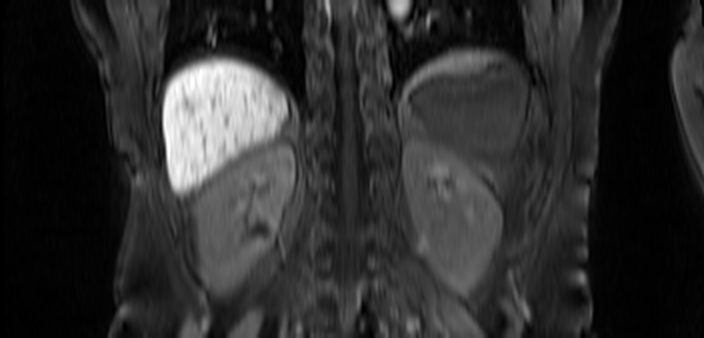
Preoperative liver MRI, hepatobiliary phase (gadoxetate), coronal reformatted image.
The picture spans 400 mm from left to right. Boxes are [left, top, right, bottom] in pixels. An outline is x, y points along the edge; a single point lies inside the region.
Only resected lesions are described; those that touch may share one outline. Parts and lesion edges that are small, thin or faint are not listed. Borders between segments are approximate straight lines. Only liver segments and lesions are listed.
Segment 6: (192, 153). Segment 7 lies at (221, 93).